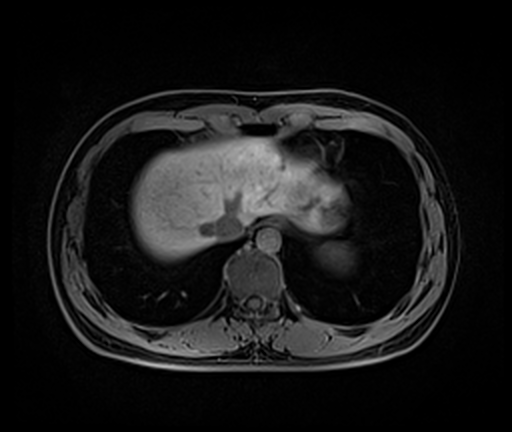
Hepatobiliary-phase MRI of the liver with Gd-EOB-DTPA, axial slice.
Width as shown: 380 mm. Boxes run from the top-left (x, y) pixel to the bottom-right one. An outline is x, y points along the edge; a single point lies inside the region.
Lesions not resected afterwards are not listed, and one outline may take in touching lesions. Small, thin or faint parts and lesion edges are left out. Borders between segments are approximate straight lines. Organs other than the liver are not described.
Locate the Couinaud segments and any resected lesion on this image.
Couinaud segment I occupies outline 240,210 247,210 250,214 253,214 255,216 255,219 251,223 248,223 247,225 245,223 242,223 240,221 240,218 238,217 238,212. Couinaud segment II lies at (236, 138) to (337, 231). Couinaud segment IV lies at outline 228,140 235,140 241,193 239,203 224,205 184,150. Couinaud segment VII lies at (136, 224) to (211, 259). Couinaud segment VIII is seen at outline 164,152 183,152 211,186 225,206 223,213 215,221 204,223 201,227 146,225 134,221 134,188 148,164. The hepatic lesion occupies (278, 164) to (285, 171), lying in Couinaud segment II, measuring 6 mm on this slice, darker than the surrounding parenchyma.